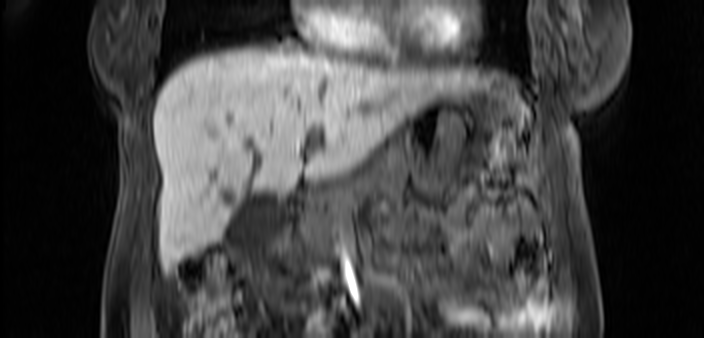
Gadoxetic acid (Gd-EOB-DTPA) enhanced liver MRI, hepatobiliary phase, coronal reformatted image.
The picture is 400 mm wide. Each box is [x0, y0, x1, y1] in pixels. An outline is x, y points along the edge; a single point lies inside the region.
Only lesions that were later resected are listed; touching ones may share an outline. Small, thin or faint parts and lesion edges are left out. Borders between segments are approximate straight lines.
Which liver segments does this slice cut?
Segments II, III, IV, V and VIII.
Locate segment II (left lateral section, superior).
Outline 325,58 342,58 357,69 406,69 409,74 462,69 465,74 484,74 485,83 472,94 433,99 416,115 405,115 374,147 319,147 324,135 320,131 320,70.
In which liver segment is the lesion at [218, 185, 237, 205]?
Segment V.
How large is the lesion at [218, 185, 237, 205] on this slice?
About 15 mm.
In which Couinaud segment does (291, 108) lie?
Segment IV (left medial section).